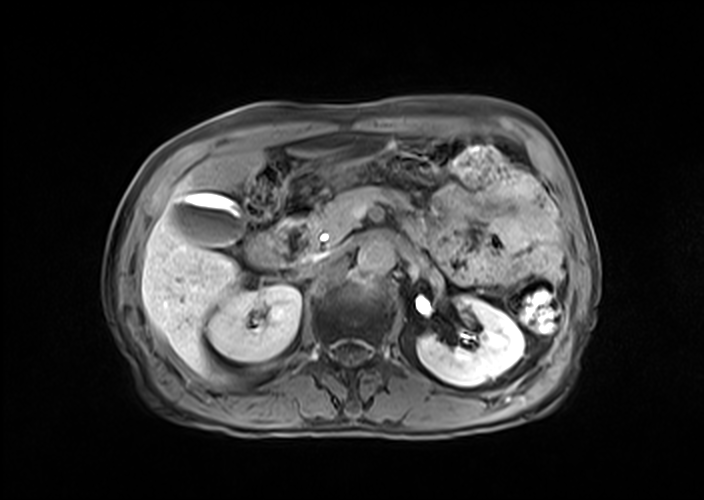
Hepatobiliary-phase MRI of the liver with Gd-EOB-DTPA, transverse slice.
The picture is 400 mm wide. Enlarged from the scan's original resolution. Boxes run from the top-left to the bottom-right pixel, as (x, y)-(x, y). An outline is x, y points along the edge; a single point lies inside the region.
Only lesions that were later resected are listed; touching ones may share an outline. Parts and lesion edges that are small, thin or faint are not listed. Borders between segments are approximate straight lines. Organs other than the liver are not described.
Anatomy and findings:
- Segment 4: (222, 174)
- Segment 5: outline (166, 212) (173, 227) (190, 244) (223, 256) (233, 266) (235, 275) (211, 305) (150, 319) (142, 291) (144, 262) (150, 236)
- Segment 6: outline (208, 306) (199, 328) (199, 345) (209, 366) (209, 373) (200, 373) (176, 353) (168, 338) (152, 320)